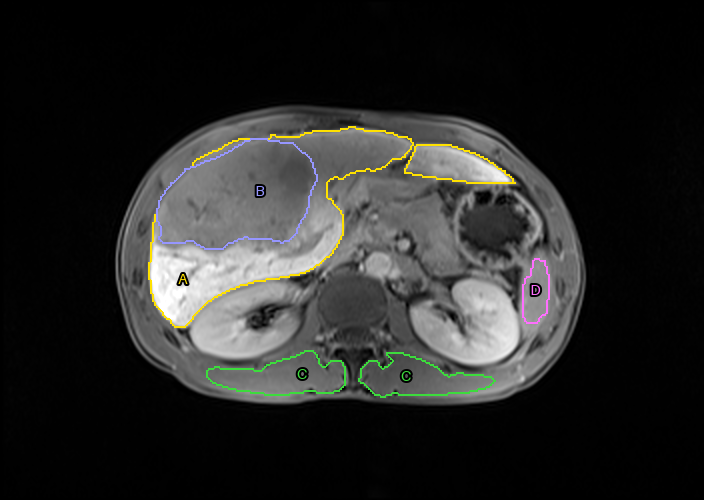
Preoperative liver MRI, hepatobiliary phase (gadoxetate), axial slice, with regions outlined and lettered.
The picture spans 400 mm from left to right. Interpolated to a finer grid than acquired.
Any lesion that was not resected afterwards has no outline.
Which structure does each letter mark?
A: liver
B: lesion (later resected)
C: back muscle group (paraspinal)
D: spleen